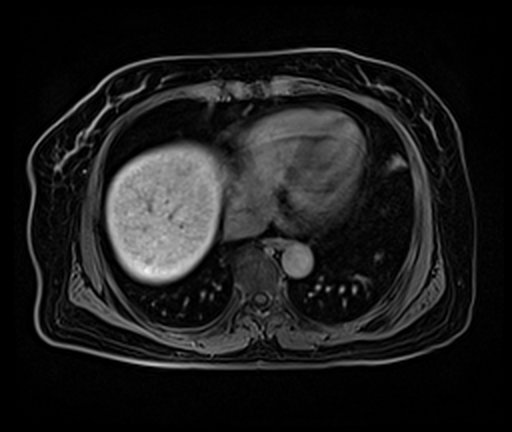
Hepatobiliary-phase MRI of the liver with Gd-EOB-DTPA, axial image.
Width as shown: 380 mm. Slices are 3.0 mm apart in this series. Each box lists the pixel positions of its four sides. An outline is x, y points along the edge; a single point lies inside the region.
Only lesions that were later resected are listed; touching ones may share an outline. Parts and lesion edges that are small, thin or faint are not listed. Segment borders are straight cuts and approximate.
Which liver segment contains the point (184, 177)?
S4.
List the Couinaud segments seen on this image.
S4, S7 and S8.
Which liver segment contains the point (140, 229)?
S8.